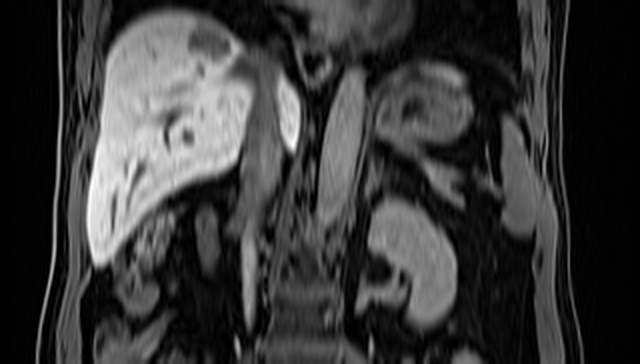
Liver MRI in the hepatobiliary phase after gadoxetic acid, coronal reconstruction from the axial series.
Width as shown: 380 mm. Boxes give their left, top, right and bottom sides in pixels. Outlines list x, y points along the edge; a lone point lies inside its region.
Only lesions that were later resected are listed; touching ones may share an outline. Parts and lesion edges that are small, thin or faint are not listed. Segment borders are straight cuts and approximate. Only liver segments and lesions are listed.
Findings:
- Segment I: left=278, top=81, right=301, bottom=151
- Segment II: (444, 73)
- Segment V: outline (175, 126) (247, 126) (247, 130) (243, 132) (238, 156) (177, 156) (177, 152) (220, 152) (222, 147) (230, 147) (232, 142) (159, 141) (152, 135) (153, 131) (173, 131)
- Segment VI: outline (103, 126) (172, 126) (151, 135) (159, 142) (231, 142) (220, 151) (177, 151) (177, 157) (237, 160) (234, 166) (221, 166) (217, 176) (191, 176) (186, 191) (167, 196) (145, 213) (110, 262) (93, 267) (86, 213) (94, 147)
- Segment VII: outline (245, 50) (249, 51) (249, 64) (248, 65) (241, 65) (239, 61) (237, 62) (236, 65) (231, 65) (228, 60) (223, 60) (222, 59) (222, 56) (232, 56) (234, 54) (234, 51) (244, 51)
- Segment VIII: left=98, top=10, right=255, bottom=126
- Focal liver lesion: left=186, top=15, right=231, bottom=65; located in segment VIII; 36 mm across on this slice; darker than the surrounding parenchyma